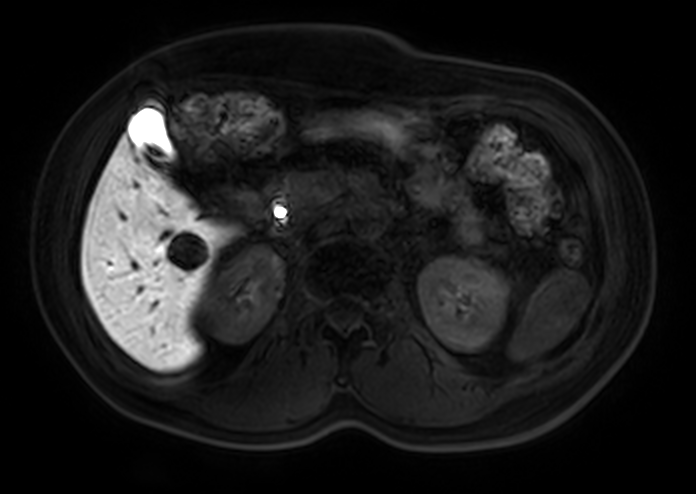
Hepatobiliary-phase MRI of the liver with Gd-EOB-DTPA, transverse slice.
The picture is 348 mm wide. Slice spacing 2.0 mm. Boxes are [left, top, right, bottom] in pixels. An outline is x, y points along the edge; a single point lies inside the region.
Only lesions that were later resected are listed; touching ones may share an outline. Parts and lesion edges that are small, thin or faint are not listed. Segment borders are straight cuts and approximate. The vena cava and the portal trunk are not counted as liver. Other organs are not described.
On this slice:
- Liver: outline 124,134 141,161 168,188 183,196 200,216 222,224 249,224 253,230 222,249 209,264 207,281 189,312 191,331 209,349 189,367 158,369 136,361 108,335 88,293 84,277 86,224 100,170
- Spleen: outline 558,276 577,278 583,284 583,307 559,341 529,359 514,359 508,353 508,342 512,341 520,314 530,305 534,292
- Right paraspinal muscle group: outline 280,340 335,342 337,371 331,384 333,397 317,413 289,427 234,429 210,421 202,413 202,404 216,390 251,370
- Left paraspinal muscle group: outline 394,338 409,338 426,358 470,384 491,388 493,401 477,415 449,419 406,419 370,403 354,385 352,360 362,340 373,340 387,348
No lesion that was later resected is cut by this slice.